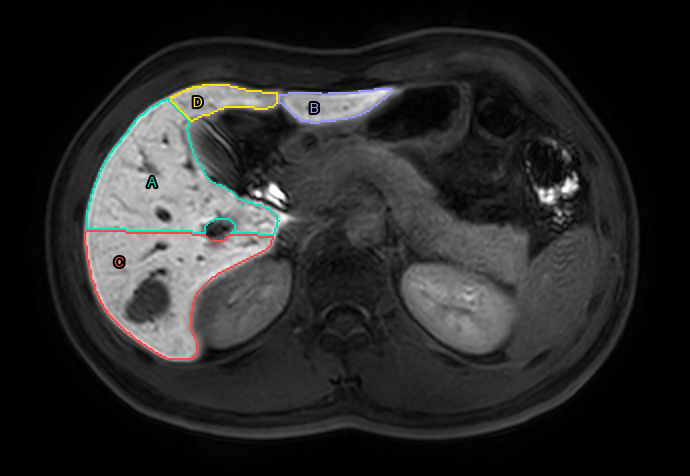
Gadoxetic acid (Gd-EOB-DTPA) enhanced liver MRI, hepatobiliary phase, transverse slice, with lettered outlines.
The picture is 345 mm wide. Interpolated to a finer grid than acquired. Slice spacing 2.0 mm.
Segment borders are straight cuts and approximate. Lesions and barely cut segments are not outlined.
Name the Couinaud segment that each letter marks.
A: segment V (right anterior section, inferior)
B: segment III (left lateral section, inferior)
C: segment VI (right posterior section, inferior)
D: segment IV (left medial section)